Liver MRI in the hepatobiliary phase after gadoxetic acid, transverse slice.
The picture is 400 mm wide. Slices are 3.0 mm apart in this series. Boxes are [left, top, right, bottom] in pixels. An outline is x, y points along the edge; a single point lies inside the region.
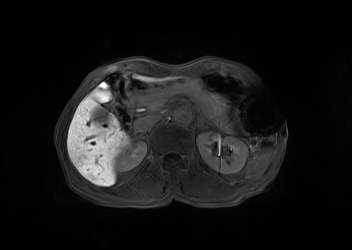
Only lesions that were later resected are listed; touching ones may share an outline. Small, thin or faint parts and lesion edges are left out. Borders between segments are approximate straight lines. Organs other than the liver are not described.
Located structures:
- Segment 3: outline 133,74 142,75 151,78 160,78 161,77 166,77 167,76 172,76 173,77 177,77 177,78 174,78 166,81 148,82 136,78 133,78
- Segment 5: outline 86,95 90,96 101,106 95,110 95,118 105,120 111,113 123,130 123,133 118,136 67,145 71,121 79,103
- Segment 6: outline 123,134 127,136 128,141 114,157 111,166 114,175 114,182 111,185 105,186 91,181 85,177 70,160 68,146 118,137